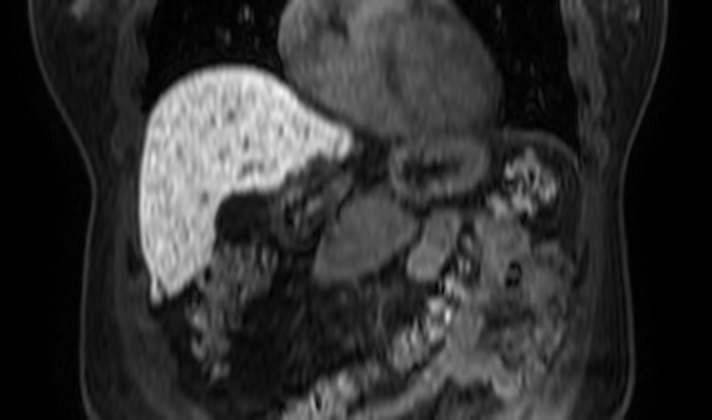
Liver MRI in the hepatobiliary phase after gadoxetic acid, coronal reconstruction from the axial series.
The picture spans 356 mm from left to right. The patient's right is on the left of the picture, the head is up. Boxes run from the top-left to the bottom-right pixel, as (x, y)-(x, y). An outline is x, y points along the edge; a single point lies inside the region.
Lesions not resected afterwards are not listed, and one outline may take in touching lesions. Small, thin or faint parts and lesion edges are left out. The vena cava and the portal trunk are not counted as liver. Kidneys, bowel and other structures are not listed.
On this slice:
- Liver: outline (209, 68) (252, 68) (264, 72) (282, 84) (303, 108) (337, 128) (344, 128) (349, 146) (344, 155) (313, 155) (304, 167) (291, 171) (276, 187) (266, 191) (233, 191) (225, 195) (217, 205) (213, 221) (215, 238) (207, 262) (176, 291) (159, 291) (155, 295) (140, 234) (140, 173) (146, 133) (162, 97) (181, 80)
No lesion that was later resected is cut by this slice.